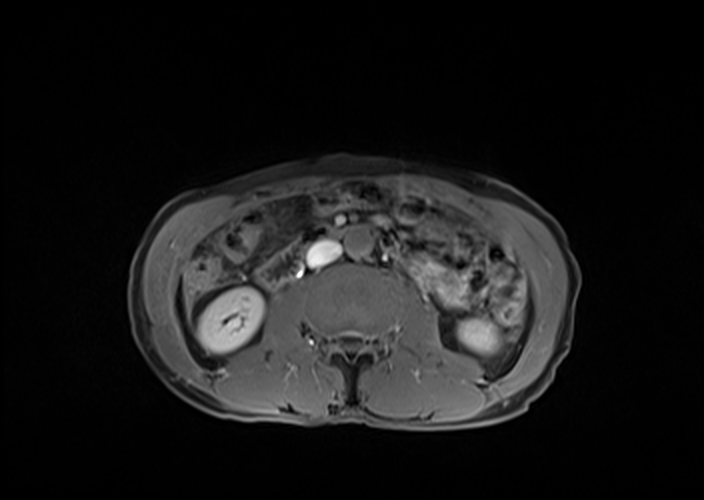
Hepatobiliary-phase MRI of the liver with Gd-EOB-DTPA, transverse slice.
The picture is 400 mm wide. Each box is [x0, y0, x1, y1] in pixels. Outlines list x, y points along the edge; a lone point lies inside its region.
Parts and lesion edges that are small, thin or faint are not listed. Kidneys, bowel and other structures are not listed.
Located structures:
- Right paraspinal musculature: (308, 390)
- Left paraspinal musculature: [360, 358, 483, 415]